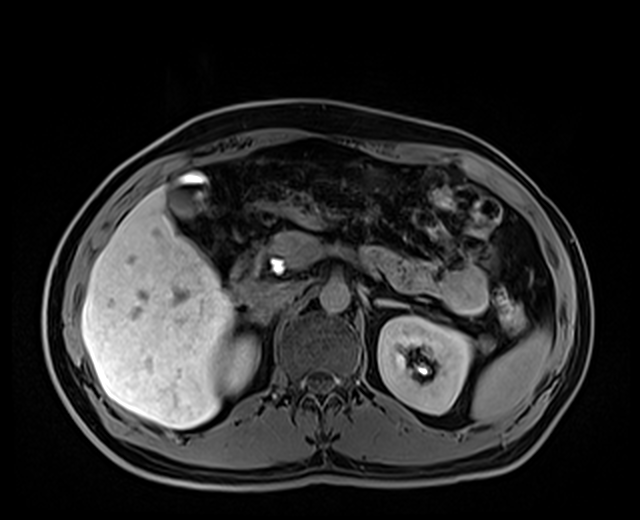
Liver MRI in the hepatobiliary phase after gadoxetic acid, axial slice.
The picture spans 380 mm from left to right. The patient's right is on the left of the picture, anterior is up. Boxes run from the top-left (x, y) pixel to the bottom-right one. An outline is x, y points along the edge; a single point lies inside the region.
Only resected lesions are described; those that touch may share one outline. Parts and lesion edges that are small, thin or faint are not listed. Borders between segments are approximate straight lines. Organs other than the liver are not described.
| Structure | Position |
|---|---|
| segment V | outline 144,198 163,210 175,235 185,240 215,274 229,309 84,331 84,304 94,264 122,220 |
| segment VI | outline 228,310 231,314 229,323 219,336 211,358 211,383 217,409 211,417 191,427 164,425 110,397 84,341 84,332 90,330 |
No lesion that was later resected is cut by this slice.